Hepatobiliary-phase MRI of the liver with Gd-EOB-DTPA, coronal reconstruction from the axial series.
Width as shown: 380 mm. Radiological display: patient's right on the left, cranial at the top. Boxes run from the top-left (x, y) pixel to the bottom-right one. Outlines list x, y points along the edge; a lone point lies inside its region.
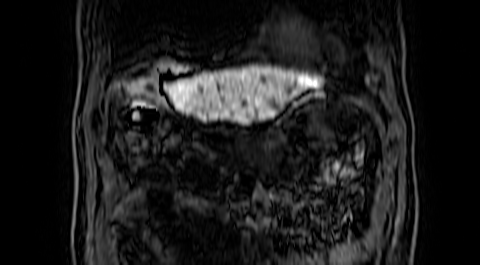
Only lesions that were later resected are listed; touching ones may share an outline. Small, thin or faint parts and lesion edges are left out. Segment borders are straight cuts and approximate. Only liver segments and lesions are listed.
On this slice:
- Segment II: (251, 78)
- Segment III: (244, 106)
- Segment IV: (183, 93)